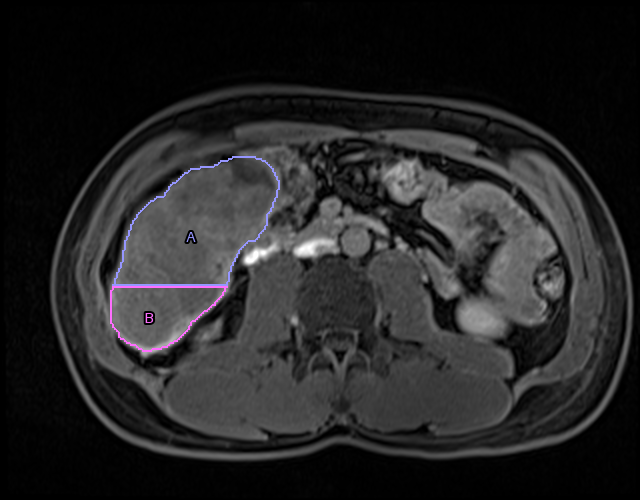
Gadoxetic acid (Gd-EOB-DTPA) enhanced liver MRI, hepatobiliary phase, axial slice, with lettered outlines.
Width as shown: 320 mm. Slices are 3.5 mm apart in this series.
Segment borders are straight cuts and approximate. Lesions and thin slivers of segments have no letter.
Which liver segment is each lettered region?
A: segment V
B: segment VI